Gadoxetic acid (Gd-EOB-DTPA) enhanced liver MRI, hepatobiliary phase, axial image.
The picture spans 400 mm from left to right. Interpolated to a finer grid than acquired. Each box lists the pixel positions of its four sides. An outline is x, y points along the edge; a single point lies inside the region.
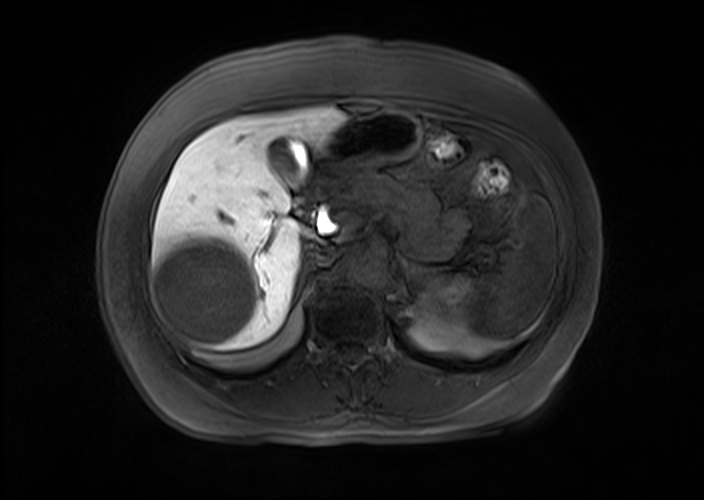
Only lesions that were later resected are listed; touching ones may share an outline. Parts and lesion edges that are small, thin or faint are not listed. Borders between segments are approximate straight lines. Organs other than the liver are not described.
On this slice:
- Segment IV: left=256, top=108, right=345, bottom=143
- Segment V: outline (246, 116) (255, 116) (267, 138) (269, 147) (265, 165) (289, 196) (289, 209) (283, 217) (291, 218) (297, 224) (295, 255) (156, 205) (174, 160) (190, 142) (208, 130)
- Segment VI: outline (156, 206) (283, 250) (297, 258) (287, 309) (271, 335) (245, 347) (212, 349) (184, 339) (162, 319) (152, 293) (152, 218)
- Liver lesion: left=154, top=238, right=255, bottom=343; in segment VI; measuring 64 mm on this slice; darker than the surrounding parenchyma